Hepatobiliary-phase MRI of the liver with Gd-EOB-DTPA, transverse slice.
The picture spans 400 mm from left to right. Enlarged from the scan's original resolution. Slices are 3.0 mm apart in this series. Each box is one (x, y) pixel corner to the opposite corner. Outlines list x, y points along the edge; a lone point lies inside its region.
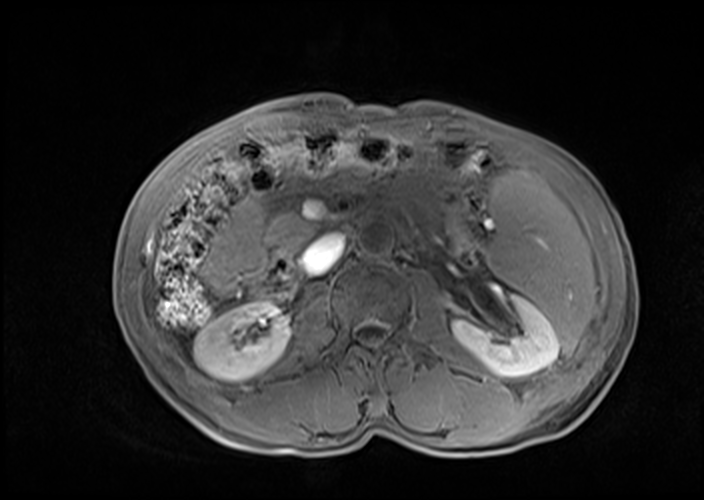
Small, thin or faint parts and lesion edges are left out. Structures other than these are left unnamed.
{"spleen": "(488, 170) to (593, 355)", "right paraspinal muscle group (erector spinae)": "(234, 358) to (363, 439)", "left paraspinal muscle group (erector spinae)": "(384, 360) to (511, 443)"}